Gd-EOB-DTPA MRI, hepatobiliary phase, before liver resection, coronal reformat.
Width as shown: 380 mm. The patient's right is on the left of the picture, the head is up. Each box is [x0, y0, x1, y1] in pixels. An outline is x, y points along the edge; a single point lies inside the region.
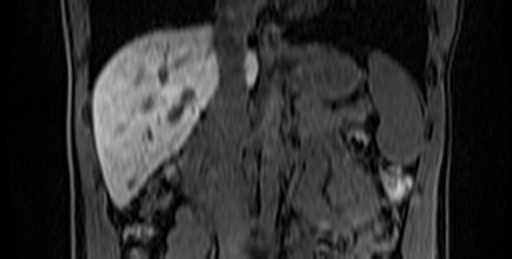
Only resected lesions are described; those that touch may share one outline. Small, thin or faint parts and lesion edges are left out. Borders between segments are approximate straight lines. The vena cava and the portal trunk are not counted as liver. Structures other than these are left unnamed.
The liver lies at outline 189,24 208,24 211,29 209,51 217,61 217,83 179,148 165,157 147,175 125,205 116,205 106,184 96,148 96,82 102,69 116,55 118,49 128,45 131,40 137,40 145,32 157,32 159,28 187,28 and outline 246,53 255,53 257,57 257,75 252,84 246,83 242,71 242,61. The spleen occupies outline 374,49 383,49 395,61 409,78 415,94 417,116 421,118 423,128 417,130 413,160 408,165 389,161 378,148 382,114 374,99 370,79 370,57.
This slice passes through no resected lesion.